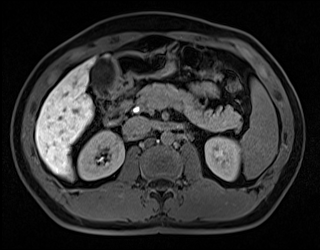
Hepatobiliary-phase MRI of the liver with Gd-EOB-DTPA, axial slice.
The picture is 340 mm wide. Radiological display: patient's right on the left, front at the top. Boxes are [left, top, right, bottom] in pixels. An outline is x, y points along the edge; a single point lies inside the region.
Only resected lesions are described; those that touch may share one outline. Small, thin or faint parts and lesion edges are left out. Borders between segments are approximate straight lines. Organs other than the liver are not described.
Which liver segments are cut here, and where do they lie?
Segment V (right anterior section, inferior) occupies [40, 62, 91, 118]. Segment VI (right posterior section, inferior) occupies [36, 117, 89, 177].
No resected lesion lies on this slice.